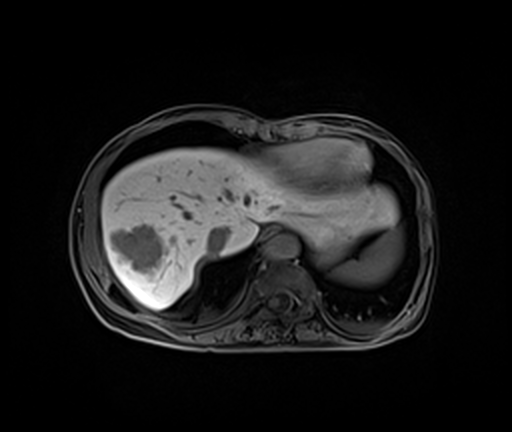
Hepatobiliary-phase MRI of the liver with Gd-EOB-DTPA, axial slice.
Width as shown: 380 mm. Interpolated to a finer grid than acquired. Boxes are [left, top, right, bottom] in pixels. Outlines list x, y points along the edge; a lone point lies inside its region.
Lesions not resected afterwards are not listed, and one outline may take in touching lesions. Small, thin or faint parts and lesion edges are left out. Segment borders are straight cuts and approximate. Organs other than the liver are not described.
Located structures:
- S1: outline 234,218 245,218 246,220 255,222 257,224 257,233 249,245 246,245 243,249 240,249 235,253 224,255 222,253 222,248 228,239 228,228 226,227 226,222 229,222
- S2: outline 234,156 267,168 284,186 310,196 331,196 362,188 383,188 391,194 395,202 395,221 391,225 360,233 337,249 322,249 287,223 256,223 246,219 246,206
- S4: outline 200,148 233,154 239,187 241,188 241,197 245,206 245,217 238,217 224,194 218,189 218,186 212,181 198,158 192,153 192,150 199,150
- S7: outline 116,174 209,232 205,251 193,264 193,277 189,287 165,307 156,309 136,299 120,281 108,259 102,229 102,198 106,186
- S8: outline 172,150 191,150 237,217 208,231 193,219 120,175 124,168 138,160
- Hepatic lesion: outline 144,224 149,224 163,238 167,246 167,255 163,256 161,267 152,267 149,271 136,273 132,271 130,260 110,245 110,234 114,230; located in S7; measuring 45 mm on this slice; hypointense to the surrounding liver